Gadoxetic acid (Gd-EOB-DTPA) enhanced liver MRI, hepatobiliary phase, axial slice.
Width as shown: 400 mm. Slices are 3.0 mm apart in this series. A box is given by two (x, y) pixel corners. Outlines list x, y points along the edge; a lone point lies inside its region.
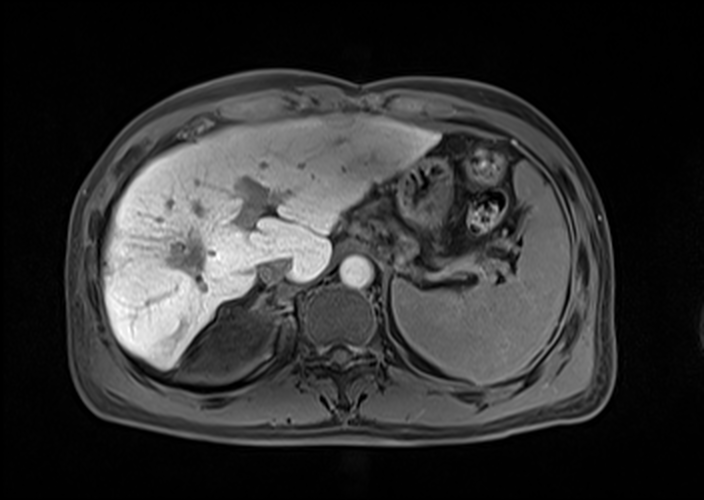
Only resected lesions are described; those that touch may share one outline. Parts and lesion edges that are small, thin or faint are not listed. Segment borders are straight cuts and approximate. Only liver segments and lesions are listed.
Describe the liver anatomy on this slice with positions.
Segment I (caudate lobe) lies at (310, 252). Segment II (left lateral section, superior) is seen at (323, 162). Segment IV (left medial section): (212, 170). Segment VII (right posterior section, superior) lies at (156, 319). Segment VIII (right anterior section, superior): (158, 232).